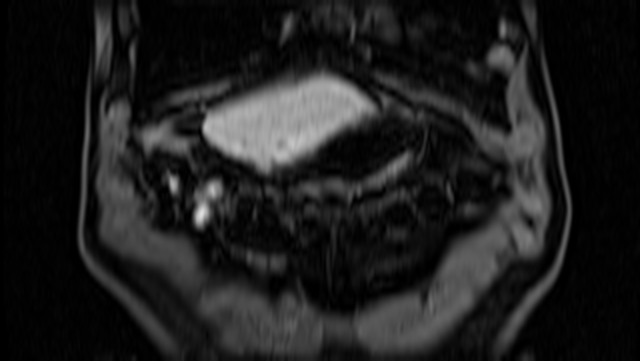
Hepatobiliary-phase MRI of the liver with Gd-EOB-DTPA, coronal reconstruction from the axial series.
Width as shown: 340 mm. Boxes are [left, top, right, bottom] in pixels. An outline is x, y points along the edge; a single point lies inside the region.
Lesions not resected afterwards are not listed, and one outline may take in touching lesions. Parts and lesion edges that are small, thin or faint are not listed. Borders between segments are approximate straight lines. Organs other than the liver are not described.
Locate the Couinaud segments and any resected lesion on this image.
Segment II (left lateral section, superior): outline 317,73 336,73 356,85 359,96 377,105 365,117 355,117 331,140 206,139 244,130 280,105 279,90 314,79. Segment III (left lateral section, inferior) is seen at outline 210,141 331,141 331,145 323,146 316,157 307,157 304,163 285,168 281,179 262,179 250,163 233,163 222,151 213,151. Segment IV (left medial section) is seen at outline 267,85 285,85 277,91 278,106 271,106 244,129 205,135 207,113 212,113 215,107 232,107 234,102 244,100 247,90 264,90.